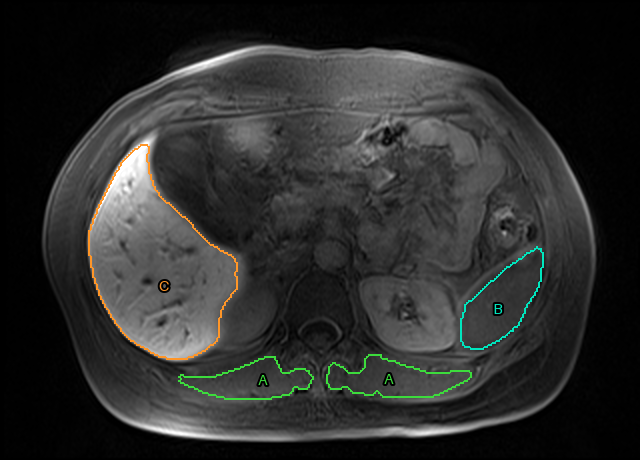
Gd-EOB-DTPA MRI, hepatobiliary phase, before liver resection, axial image, with regions outlined and lettered.
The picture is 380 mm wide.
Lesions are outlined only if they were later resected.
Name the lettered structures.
A: paraspinal musculature
B: spleen
C: liver